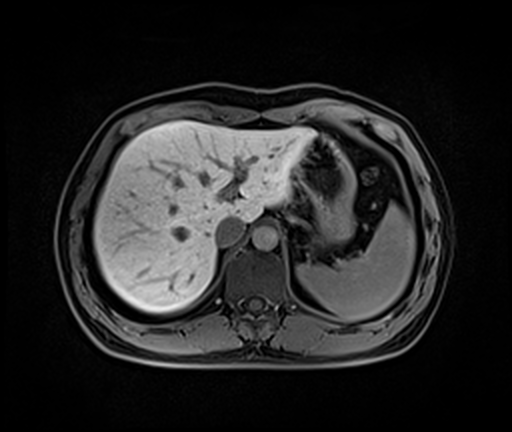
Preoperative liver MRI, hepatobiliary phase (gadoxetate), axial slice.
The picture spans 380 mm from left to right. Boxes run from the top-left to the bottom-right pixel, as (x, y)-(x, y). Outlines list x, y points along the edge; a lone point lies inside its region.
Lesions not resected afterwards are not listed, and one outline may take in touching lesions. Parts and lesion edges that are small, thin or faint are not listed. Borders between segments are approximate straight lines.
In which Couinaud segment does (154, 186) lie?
Couinaud segment VIII.
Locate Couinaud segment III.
Outline (286, 128) (313, 130) (313, 137) (303, 148) (299, 159) (289, 168) (289, 193) (281, 201) (271, 205) (262, 205) (249, 197) (242, 197) (240, 186) (248, 177) (248, 164) (242, 161) (238, 130).
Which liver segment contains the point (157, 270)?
Couinaud segment VII.
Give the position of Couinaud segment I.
Outline (236, 198) (249, 198) (261, 204) (263, 211) (253, 221) (242, 221) (237, 217) (224, 217) (222, 215) (222, 202) (229, 202).
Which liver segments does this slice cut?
Couinaud segments I, III, IV, VII and VIII.